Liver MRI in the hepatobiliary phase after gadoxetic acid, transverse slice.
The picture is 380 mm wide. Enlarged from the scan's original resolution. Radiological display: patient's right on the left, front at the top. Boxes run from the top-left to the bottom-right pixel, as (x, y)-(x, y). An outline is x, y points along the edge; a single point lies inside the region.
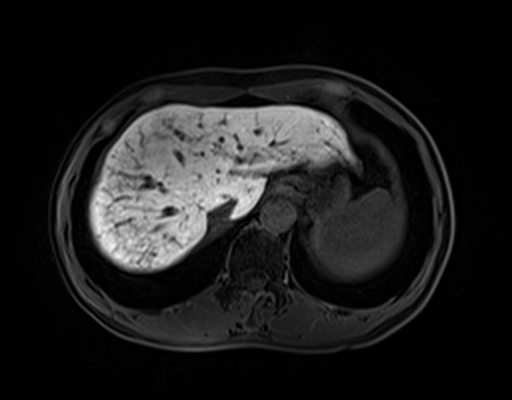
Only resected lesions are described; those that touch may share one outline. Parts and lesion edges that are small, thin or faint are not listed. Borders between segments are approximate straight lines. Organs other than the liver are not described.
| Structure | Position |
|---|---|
| Couinaud segment I | (245, 189) |
| Couinaud segment II | (269, 137) |
| Couinaud segment IV | (198, 135) |
| Couinaud segment VII | (137, 240) |
| Couinaud segment VIII | (141, 173) |
No resected lesion lies on this slice.